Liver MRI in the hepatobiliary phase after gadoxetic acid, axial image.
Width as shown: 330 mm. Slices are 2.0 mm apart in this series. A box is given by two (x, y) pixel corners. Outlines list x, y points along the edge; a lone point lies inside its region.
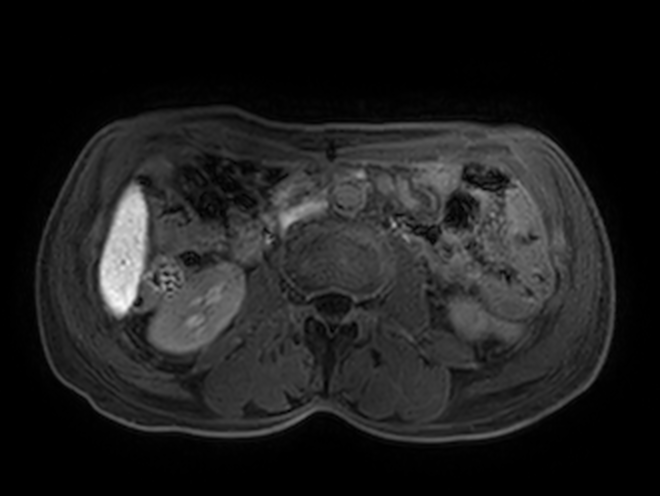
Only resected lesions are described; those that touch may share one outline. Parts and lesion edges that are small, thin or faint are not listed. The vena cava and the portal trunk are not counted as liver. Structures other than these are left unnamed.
The liver lies at outline (130, 188) (137, 188) (145, 206) (143, 257) (135, 295) (125, 311) (116, 311) (102, 291) (100, 266) (116, 212). The right paraspinal muscle group (erector spinae) occupies outline (274, 322) (261, 359) (283, 354) (288, 340) (305, 346) (311, 377) (303, 393) (284, 389) (291, 407) (281, 409) (258, 407) (253, 397) (239, 415) (212, 409) (204, 399) (212, 370). The left paraspinal muscle group (erector spinae) occupies outline (384, 340) (419, 356) (426, 368) (449, 374) (449, 401) (437, 415) (370, 417) (350, 397) (342, 383) (348, 360) (356, 350) (367, 350) (373, 369) (383, 366).